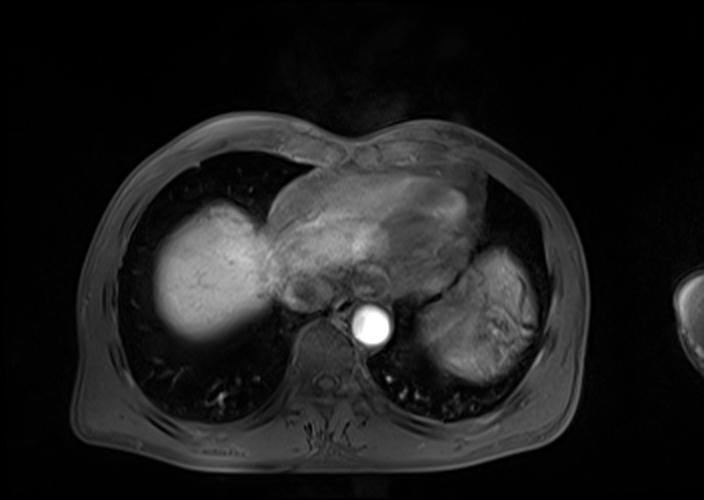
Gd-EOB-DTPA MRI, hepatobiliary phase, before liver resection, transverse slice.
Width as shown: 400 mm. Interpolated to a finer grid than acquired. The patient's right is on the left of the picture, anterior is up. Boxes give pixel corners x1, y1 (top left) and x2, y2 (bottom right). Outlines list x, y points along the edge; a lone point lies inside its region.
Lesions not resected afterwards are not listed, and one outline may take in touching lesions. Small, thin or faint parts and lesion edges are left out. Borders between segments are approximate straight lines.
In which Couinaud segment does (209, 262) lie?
Segment VIII.
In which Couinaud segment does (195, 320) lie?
Segment VII.
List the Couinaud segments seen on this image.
Segments IV, VII and VIII.